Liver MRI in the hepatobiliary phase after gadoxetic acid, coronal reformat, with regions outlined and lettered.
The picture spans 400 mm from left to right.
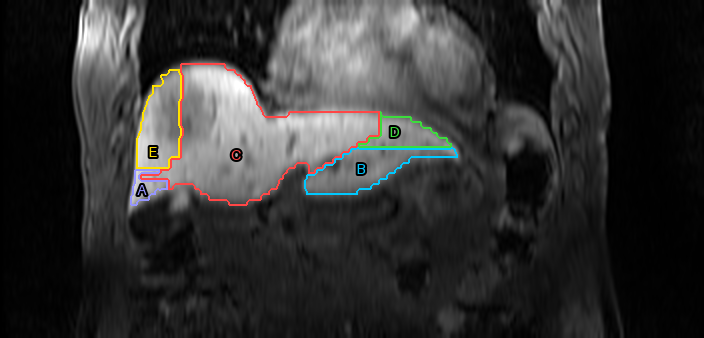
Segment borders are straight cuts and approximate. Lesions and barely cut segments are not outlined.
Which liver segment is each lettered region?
A: segment V
B: segment III
C: segment IV
D: segment II
E: segment VIII